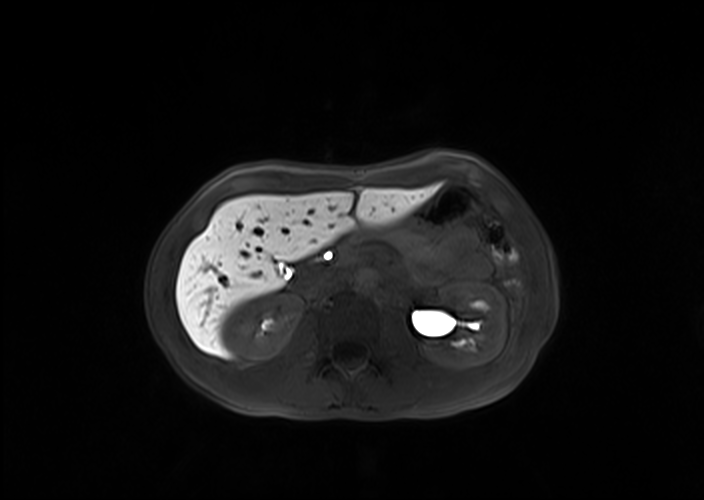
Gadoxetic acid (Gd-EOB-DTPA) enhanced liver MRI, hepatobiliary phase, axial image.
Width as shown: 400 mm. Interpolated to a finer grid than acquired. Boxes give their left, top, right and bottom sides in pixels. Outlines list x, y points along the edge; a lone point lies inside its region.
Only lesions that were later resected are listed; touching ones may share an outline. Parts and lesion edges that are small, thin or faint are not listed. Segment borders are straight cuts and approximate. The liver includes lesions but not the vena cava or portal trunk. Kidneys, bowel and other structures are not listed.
{"liver": "outline (434, 180) (443, 182) (437, 193) (397, 223) (366, 227) (354, 215) (349, 229) (327, 247) (297, 261) (278, 259) (275, 271) (283, 285) (238, 301) (219, 324) (221, 343) (231, 352) (229, 359) (202, 353) (188, 337) (176, 301) (180, 258) (184, 248) (206, 231) (214, 210) (226, 200) (238, 194) (351, 192) (359, 196) (366, 188) (409, 188)", "right paraspinal muscle group": "(290, 387)", "left paraspinal muscle group": "outline (394, 368) (411, 368) (420, 374) (477, 372) (479, 377) (471, 393) (451, 405) (418, 407) (412, 403) (391, 411) (376, 411) (373, 407) (364, 407) (356, 401) (356, 392) (364, 378) (383, 380) (391, 386) (394, 381)"}
No lesion that was later resected is cut by this slice.